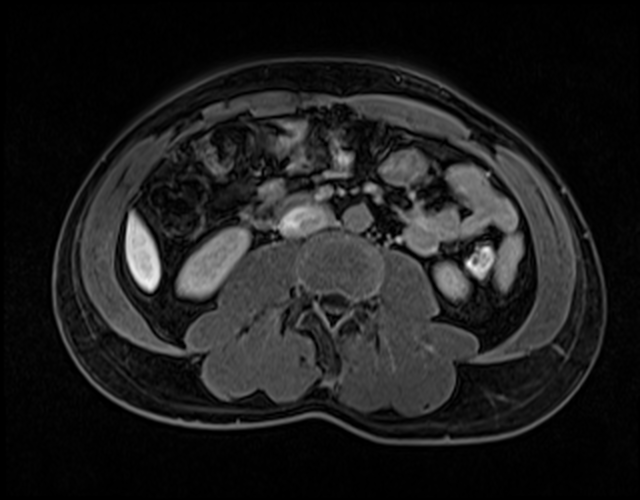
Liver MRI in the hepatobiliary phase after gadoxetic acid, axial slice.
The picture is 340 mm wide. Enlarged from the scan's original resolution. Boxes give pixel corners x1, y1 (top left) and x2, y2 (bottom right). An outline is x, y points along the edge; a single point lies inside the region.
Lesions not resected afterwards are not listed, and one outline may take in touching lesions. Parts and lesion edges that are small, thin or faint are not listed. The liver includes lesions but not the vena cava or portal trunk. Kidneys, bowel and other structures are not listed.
{"liver": "outline 130,216 133,216 143,226 157,256 159,277 151,289 144,287 136,279 128,263 126,226"}
This slice passes through no resected lesion.